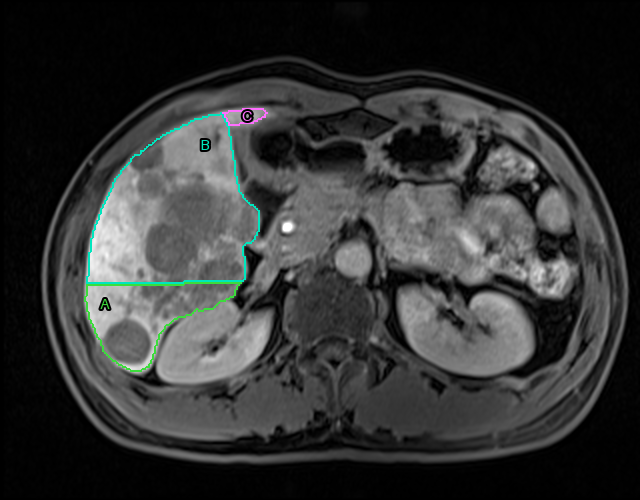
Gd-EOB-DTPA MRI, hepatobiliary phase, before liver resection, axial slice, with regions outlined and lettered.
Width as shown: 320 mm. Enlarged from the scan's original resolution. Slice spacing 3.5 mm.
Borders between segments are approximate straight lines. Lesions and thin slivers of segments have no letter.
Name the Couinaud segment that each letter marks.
A: segment VI
B: segment V
C: segment IV